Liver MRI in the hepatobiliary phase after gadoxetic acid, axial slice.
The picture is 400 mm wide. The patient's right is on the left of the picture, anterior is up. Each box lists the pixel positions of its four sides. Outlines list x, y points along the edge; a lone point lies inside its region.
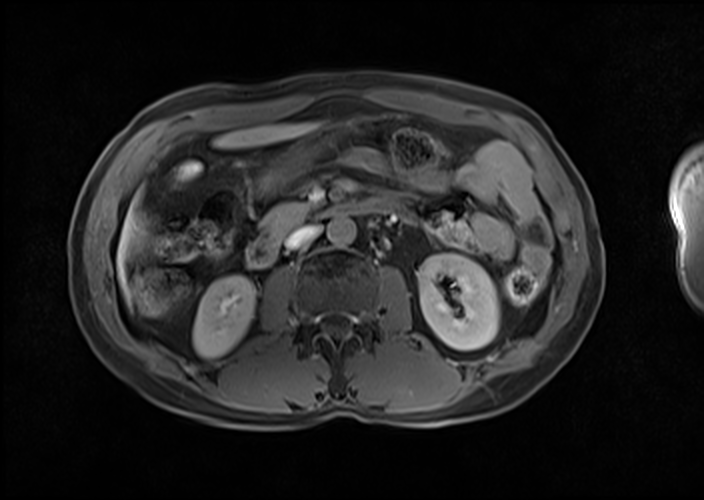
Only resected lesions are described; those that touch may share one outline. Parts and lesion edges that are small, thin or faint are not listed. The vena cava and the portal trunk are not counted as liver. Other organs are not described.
{"liver": "outline (140, 184) (143, 187) (137, 198) (137, 207) (133, 218) (133, 243) (131, 244) (133, 249) (127, 252) (127, 291) (131, 294) (131, 305) (129, 307) (133, 312) (133, 315) (130, 315) (124, 307) (124, 300) (120, 291) (116, 256) (118, 255) (118, 246) (120, 245) (122, 228) (126, 221) (126, 214) and box left=214, top=122, right=319, bottom=147", "right back muscle group (paraspinal)": "left=216, top=346, right=327, bottom=409", "left back muscle group (paraspinal)": "left=344, top=344, right=457, bottom=411"}